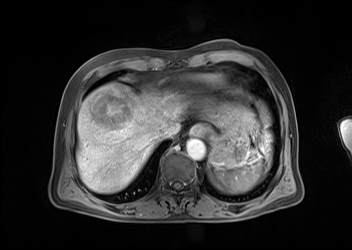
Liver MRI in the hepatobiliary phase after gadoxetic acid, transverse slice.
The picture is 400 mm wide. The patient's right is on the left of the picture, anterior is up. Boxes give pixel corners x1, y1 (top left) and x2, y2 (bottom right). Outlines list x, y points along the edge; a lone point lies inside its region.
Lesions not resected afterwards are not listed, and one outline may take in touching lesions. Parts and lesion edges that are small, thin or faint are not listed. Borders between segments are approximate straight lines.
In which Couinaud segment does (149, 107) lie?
S4.
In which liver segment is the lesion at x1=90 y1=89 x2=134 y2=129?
S8, extending into S4.
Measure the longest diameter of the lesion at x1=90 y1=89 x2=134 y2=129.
About 52 mm.
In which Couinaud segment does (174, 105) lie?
S2.
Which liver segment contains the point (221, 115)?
S2.
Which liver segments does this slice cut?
S1, S2, S4, S7 and S8.
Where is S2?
Outline 167,94 179,96 186,104 184,110 179,116 176,119 169,121 161,97 and point (221, 115).
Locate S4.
Outline 113,83 120,84 128,88 136,96 139,96 143,93 151,93 160,97 167,116 167,124 160,129 95,92 100,88.
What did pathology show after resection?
Hepatocellular carcinoma.